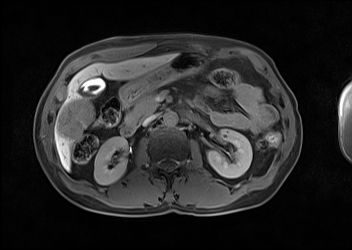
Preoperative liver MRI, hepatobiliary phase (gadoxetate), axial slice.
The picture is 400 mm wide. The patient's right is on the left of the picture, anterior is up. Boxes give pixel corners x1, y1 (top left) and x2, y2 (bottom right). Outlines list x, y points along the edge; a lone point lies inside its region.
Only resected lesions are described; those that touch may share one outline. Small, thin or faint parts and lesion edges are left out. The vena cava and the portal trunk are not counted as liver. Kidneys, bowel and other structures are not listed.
Liver: outline 169,53 180,53 159,67 130,80 108,79 102,74 98,74 84,79 79,84 78,93 83,98 90,100 94,107 95,116 85,126 82,135 73,141 70,172 68,172 60,161 54,132 58,111 67,98 67,88 71,80 79,71 95,63 115,64 119,61 159,57. Right back muscle group (paraspinal): outline 137,177 146,177 151,186 153,179 163,182 162,195 157,199 157,202 154,205 143,203 140,206 124,206 114,203 107,198 106,192 109,188 117,185 124,186 127,182. Left back muscle group (paraspinal): outline 189,175 198,176 225,187 228,190 227,199 214,206 180,204 178,202 179,196 174,194 172,185 176,179 186,179. The lesion lies at outline 82,98 87,99 93,105 95,111 93,120 82,129 82,135 76,140 60,136 56,131 56,124 62,108 68,102, 53 mm across on this slice, hypointense relative to the liver.